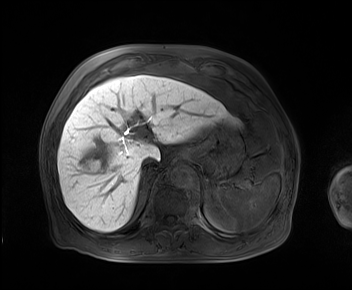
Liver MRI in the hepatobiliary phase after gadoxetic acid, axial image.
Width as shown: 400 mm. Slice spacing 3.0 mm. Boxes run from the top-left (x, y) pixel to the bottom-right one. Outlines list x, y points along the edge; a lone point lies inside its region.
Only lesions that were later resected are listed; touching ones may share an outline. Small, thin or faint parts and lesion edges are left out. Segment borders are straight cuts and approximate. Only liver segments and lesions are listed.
Segment I (caudate lobe): outline 143,143 150,143 157,147 159,149 160,159 158,160 153,156 146,156 145,157 141,151 142,150 141,146. Segment II (left lateral section, superior) occupies outline 139,75 167,78 191,86 218,101 233,116 242,122 242,125 217,121 186,140 177,143 163,143 155,137 146,117 139,111 135,84 135,76. Segment IV (left medial section) lies at outline 117,77 134,77 138,106 138,111 136,111 132,116 129,117 119,128 84,97 93,88 102,82. Segment VII (right posterior section, superior): outline 137,165 140,165 140,172 134,204 127,220 119,227 108,231 90,228 83,224 66,204 60,180 67,181. Segment VIII (right anterior section, superior) is seen at outline 84,98 132,141 140,146 140,151 144,157 140,164 67,180 61,180 59,178 57,154 62,132 75,107. The liver lesion occupies outline 97,140 104,141 112,150 106,167 94,173 88,171 83,166 81,160 85,151 93,146, located in segment VIII, measuring 40 mm on this slice, hypointense relative to the liver.